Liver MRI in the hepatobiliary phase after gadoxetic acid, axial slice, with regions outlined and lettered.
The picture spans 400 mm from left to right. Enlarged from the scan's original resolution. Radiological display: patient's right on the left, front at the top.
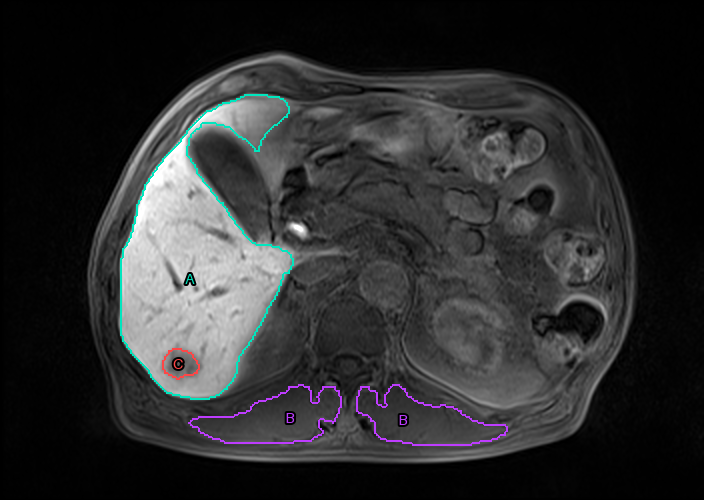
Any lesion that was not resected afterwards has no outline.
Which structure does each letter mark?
A: liver
B: paraspinal musculature
C: lesion (later resected)